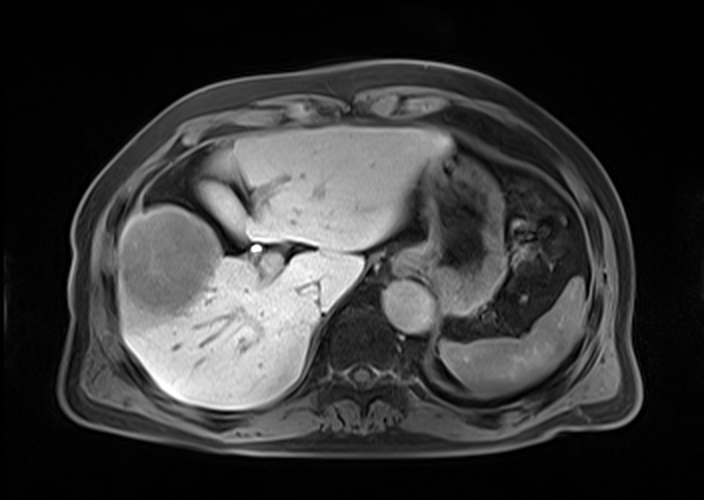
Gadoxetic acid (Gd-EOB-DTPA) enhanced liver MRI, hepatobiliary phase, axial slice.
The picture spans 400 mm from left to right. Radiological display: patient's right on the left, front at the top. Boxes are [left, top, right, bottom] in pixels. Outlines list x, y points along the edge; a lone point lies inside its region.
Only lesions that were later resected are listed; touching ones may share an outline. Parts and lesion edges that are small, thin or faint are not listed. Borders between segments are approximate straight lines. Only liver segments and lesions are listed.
Segment I is seen at (336, 270). Segment III: (339, 187). Segment IV lies at (212, 177). Segment V is seen at (174, 284). Segment VI is seen at (255, 362). The liver lesion lies at [120, 210, 219, 315], located in segment V, longest diameter 62 mm here, darker than the surrounding parenchyma.